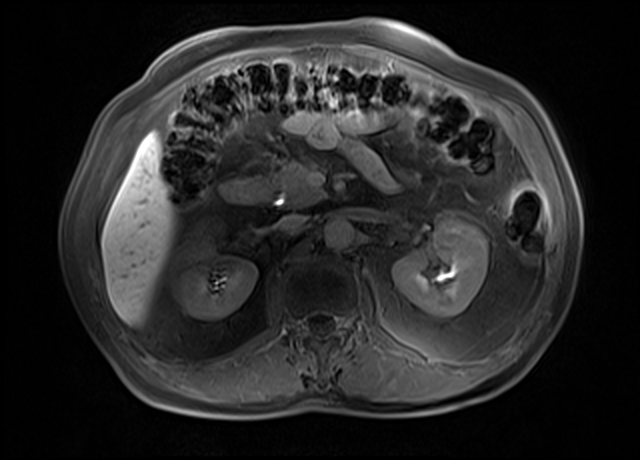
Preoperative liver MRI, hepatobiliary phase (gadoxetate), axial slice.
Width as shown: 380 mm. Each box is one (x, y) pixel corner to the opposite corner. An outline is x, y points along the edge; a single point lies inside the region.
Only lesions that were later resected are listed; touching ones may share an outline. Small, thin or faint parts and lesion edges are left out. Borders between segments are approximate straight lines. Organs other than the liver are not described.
Segment V (right anterior section, inferior) lies at outline 150,132 157,136 157,169 171,208 169,235 120,235 104,231 112,204 136,152. Segment VI (right posterior section, inferior) is seen at outline 104,232 120,236 169,236 145,315 139,323 124,321 110,301 102,257.